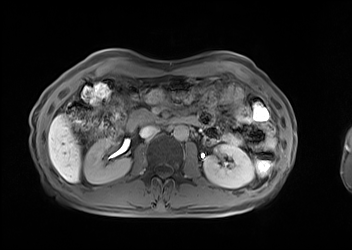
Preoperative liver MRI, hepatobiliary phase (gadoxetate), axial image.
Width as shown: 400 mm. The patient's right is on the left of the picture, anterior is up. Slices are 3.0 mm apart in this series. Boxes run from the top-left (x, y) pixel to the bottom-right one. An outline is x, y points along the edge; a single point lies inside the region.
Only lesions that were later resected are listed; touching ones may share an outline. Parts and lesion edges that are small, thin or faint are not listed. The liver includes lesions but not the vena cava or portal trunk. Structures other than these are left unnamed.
On this slice:
- Liver: (48, 114) to (80, 182)
- Right paraspinal musculature: (87, 181) to (158, 207)
- Left paraspinal musculature: (165, 184) to (233, 208)
This slice passes through no resected lesion.